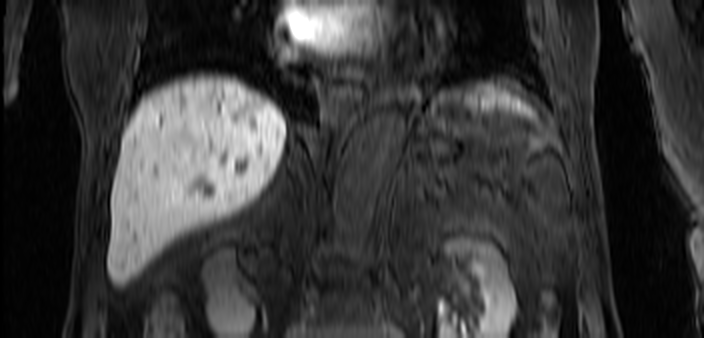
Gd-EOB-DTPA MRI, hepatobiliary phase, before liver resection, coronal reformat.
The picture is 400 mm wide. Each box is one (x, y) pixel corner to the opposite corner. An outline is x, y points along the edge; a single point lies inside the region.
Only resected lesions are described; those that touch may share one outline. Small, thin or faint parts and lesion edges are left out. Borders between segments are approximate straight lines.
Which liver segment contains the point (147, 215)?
S6.
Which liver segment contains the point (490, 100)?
S2.
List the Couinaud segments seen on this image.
S2, S6, S7 and S8.